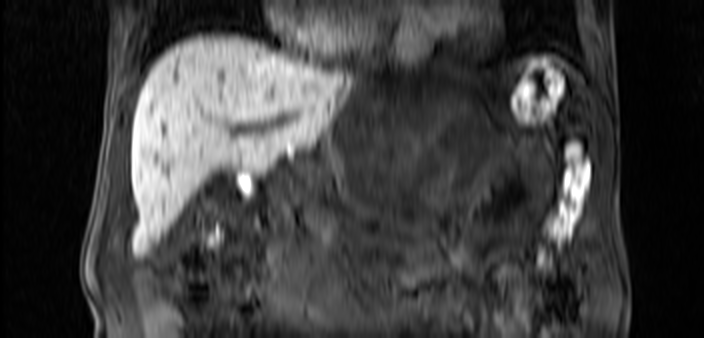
Liver MRI in the hepatobiliary phase after gadoxetic acid, coronal reconstruction from the axial series.
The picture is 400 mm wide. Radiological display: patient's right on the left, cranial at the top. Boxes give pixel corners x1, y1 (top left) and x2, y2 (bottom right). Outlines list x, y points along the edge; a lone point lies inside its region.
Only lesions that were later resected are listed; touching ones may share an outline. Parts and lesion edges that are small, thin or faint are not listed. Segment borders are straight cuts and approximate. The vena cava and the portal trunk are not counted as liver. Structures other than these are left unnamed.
The liver is seen at outline 195,32 240,32 279,58 349,79 452,74 455,90 501,117 485,125 505,162 462,200 437,200 428,216 365,216 338,199 324,147 287,147 264,173 209,173 135,263 136,96 166,48. The focal liver lesion is seen at outline 359,74 452,74 451,90 470,90 467,100 501,117 485,125 505,151 493,152 497,162 450,200 427,200 428,216 393,216 374,205 355,210 340,194 326,133, located in segment II, partly also segment III, 102 mm across on this slice, darker than the surrounding parenchyma.